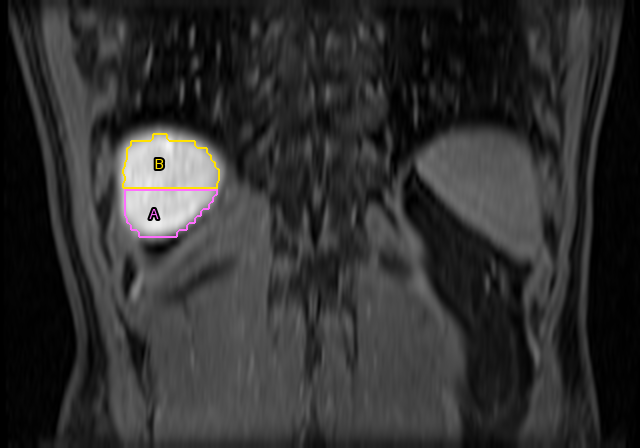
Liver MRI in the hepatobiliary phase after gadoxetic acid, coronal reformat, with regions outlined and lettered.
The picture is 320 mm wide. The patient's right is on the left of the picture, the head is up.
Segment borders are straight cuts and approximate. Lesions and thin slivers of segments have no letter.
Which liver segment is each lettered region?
A: segment 6
B: segment 7